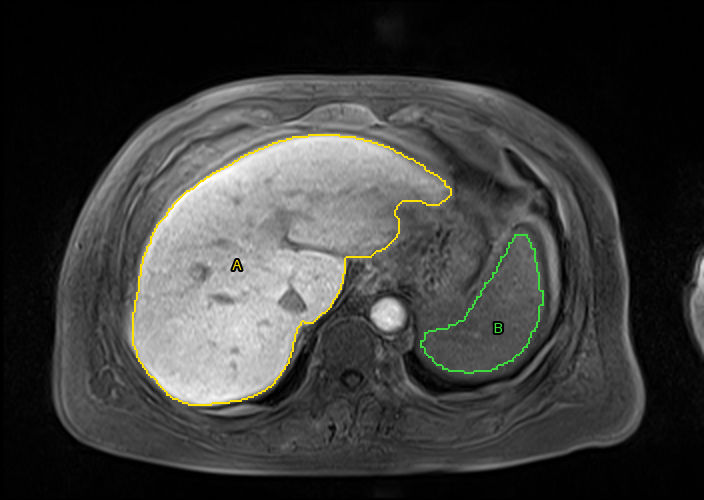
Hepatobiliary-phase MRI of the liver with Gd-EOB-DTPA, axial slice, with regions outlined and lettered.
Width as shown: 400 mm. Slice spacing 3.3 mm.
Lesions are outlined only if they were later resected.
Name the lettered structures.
A: liver
B: spleen